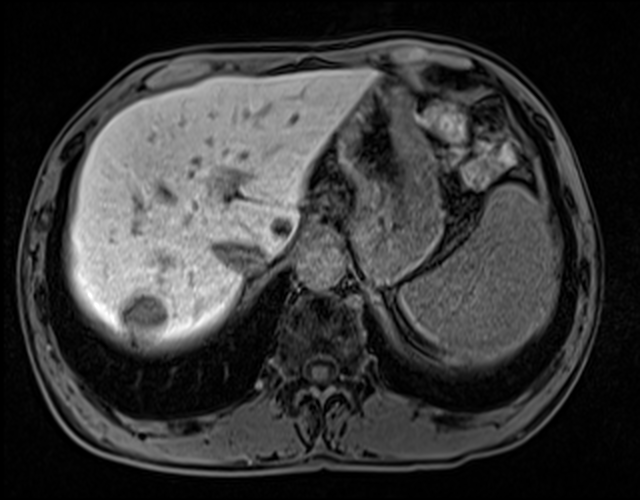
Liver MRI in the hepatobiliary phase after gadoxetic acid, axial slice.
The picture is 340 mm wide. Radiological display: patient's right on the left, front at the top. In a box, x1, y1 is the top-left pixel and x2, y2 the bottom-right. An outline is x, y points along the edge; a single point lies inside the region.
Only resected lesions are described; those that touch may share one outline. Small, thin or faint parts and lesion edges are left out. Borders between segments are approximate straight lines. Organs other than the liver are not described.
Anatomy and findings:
- Segment 1: x1=220 y1=198 x2=299 y2=259
- Segment 2: x1=228 y1=70 x2=375 y2=207
- Segment 4: outline 210,78 227,78 229,92 235,199 225,206 221,217 156,175 123,147 100,135 104,126 124,108 144,98 187,88
- Segment 7: x1=72 y1=248 x2=239 y2=347
- Segment 8: outline 98,136 123,148 142,166 217,216 223,241 207,249 72,259 70,226 78,203 78,182 90,144
- Lesion: x1=118 y1=294 x2=167 y2=347; in segment 7; 29 mm across on this slice; hypointense to the surrounding liver